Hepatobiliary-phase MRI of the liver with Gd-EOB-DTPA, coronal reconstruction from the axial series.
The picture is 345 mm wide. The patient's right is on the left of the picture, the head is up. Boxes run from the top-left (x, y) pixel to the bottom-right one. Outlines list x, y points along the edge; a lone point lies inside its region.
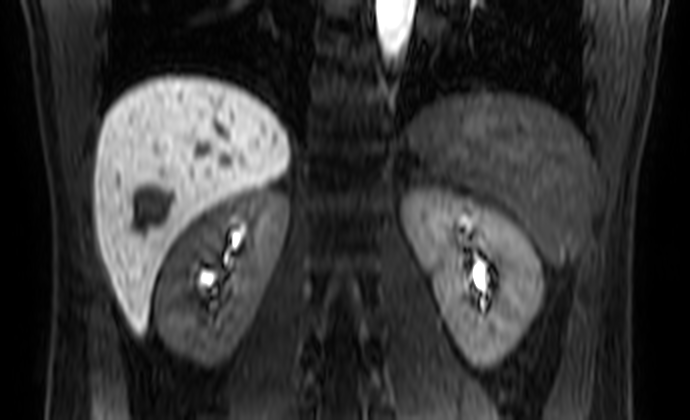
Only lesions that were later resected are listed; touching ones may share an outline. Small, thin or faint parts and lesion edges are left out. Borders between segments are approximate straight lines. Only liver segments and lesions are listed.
Segment 6 occupies outline 96,168 283,170 260,187 247,187 205,207 177,233 155,273 145,326 137,331 116,294 100,250 94,194. Segment 7 is seen at (96, 76) to (289, 167). Liver lesion: (130, 180) to (171, 235), located in segment 6, 31 mm across on this slice, hypointense relative to the liver.